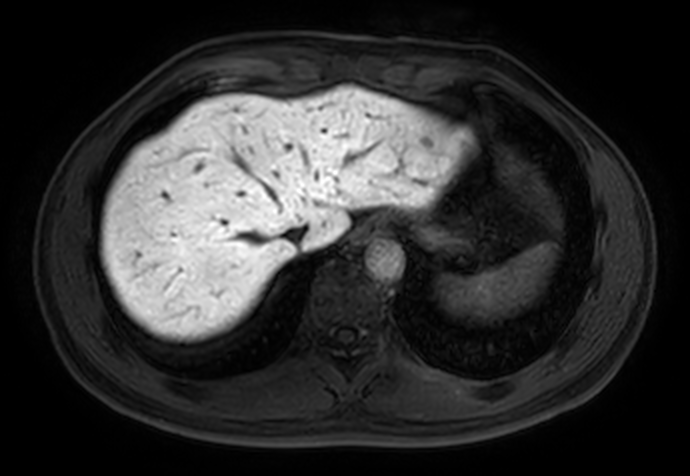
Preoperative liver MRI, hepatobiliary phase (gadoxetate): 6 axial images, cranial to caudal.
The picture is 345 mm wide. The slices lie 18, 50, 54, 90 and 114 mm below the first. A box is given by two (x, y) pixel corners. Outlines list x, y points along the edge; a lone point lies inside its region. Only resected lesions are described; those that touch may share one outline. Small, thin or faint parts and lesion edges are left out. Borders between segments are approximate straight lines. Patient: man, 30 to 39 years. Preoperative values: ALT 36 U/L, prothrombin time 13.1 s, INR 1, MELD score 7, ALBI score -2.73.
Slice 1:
Seen here: S1, S2, S4, S7 and S8.
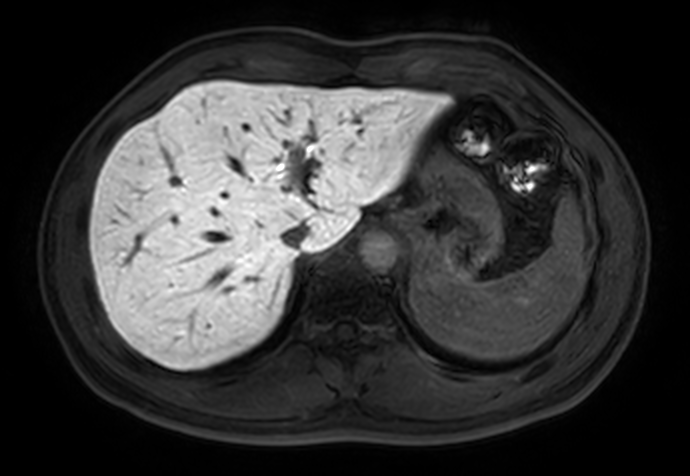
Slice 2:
Seen here: S1, S2, S4, S7 and S8.
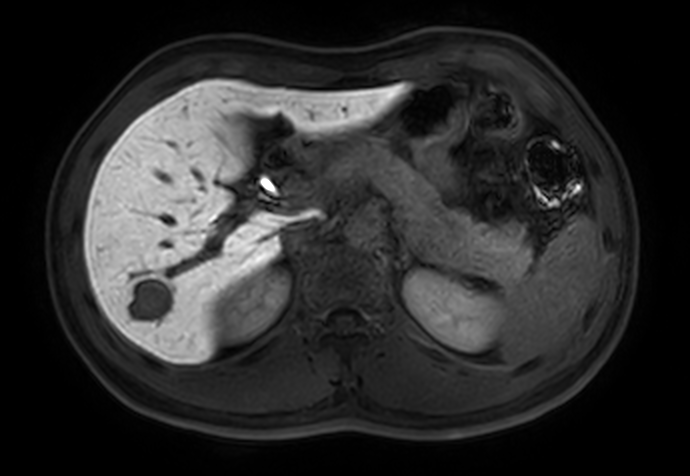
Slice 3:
Seen here: S3, S4, S5 and S6. Focal liver lesion at (128, 278)-(173, 321), located in S6, 25 mm across on this slice, hypointense to the surrounding liver.
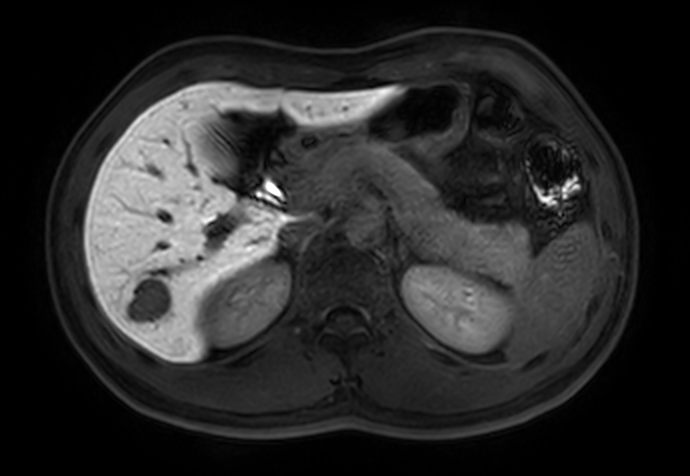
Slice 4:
Seen here: S3, S4, S5 and S6. Focal liver lesion at (128, 280)-(171, 321), lying in S6, longest diameter 25 mm here, hypointense relative to the liver.
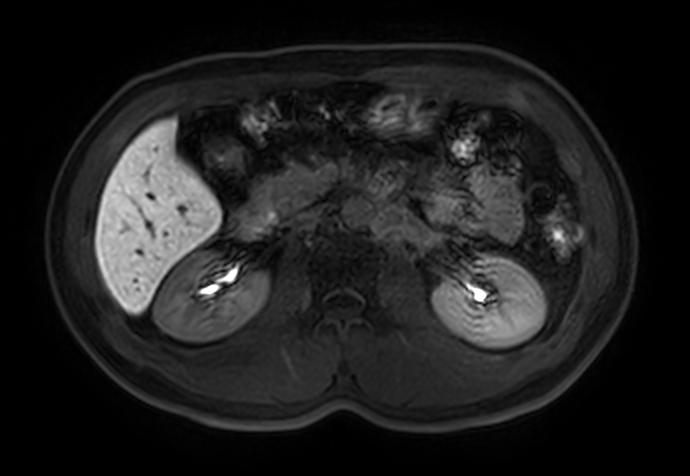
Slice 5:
Seen here: S5 and S6.
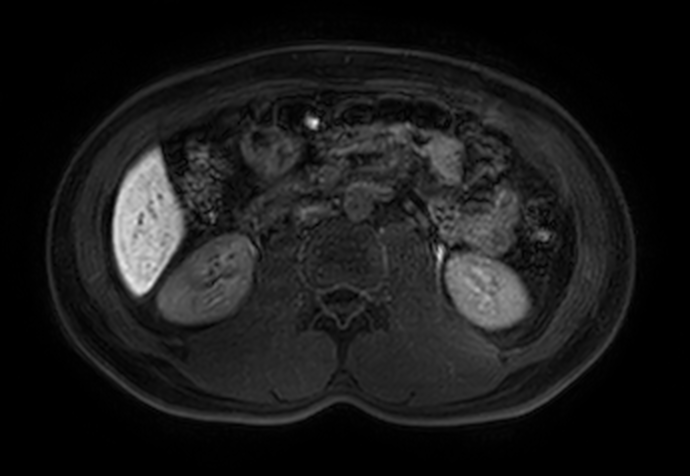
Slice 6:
Seen here: the liver.
Overall: focal liver lesion in S6, up to 25 mm across; later resected. Pathology after resection: hepatocellular carcinoma.
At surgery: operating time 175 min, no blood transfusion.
Outcome: no grade B/C post-hepatectomy liver failure.